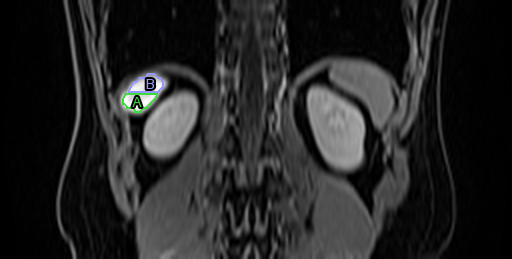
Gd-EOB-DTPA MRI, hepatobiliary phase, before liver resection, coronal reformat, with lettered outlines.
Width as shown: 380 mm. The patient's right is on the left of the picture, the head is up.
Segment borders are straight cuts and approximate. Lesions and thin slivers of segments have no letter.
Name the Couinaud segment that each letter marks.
A: S6
B: S7